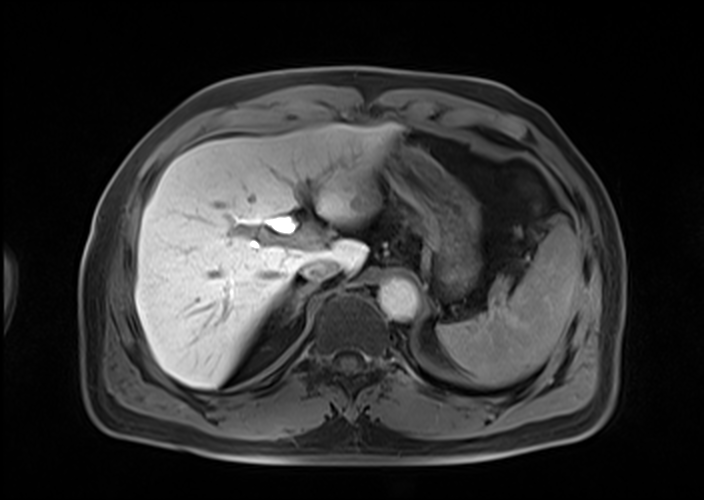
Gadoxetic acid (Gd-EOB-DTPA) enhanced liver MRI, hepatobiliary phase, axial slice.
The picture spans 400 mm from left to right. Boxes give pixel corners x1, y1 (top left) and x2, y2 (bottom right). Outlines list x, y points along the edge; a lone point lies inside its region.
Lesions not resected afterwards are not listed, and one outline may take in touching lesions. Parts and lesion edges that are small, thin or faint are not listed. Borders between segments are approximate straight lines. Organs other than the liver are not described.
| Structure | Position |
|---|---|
| segment I | outline 338,238 357,240 369,246 369,253 357,273 354,273 348,279 345,269 342,269 337,263 325,259 316,259 300,267 296,257 298,254 317,250 318,248 329,248 330,242 |
| segment III | outline 328,124 354,128 399,124 405,128 387,144 375,166 375,187 379,190 381,205 361,227 338,229 324,221 310,203 308,132 |
| segment IV | outline 288,132 307,132 309,154 309,195 290,209 289,215 298,224 313,230 321,242 321,247 297,255 290,251 202,145 220,138 277,138 |
| segment VII | outline 138,274 293,276 293,279 287,291 255,324 241,346 235,365 219,385 215,389 198,389 176,381 156,361 136,311 |
| segment VIII | outline 196,146 205,146 215,163 297,258 297,271 291,275 138,271 140,220 152,190 160,174 178,156 |
| liver lesion | outline 366,182 368,184 373,184 379,190 379,195 381,196 381,201 379,202 377,211 374,211 369,215 358,213 352,207 352,202 350,201 350,198 354,195 354,192 358,188 361,188; in segment III; longest diameter 19 mm here; darker than the surrounding parenchyma |